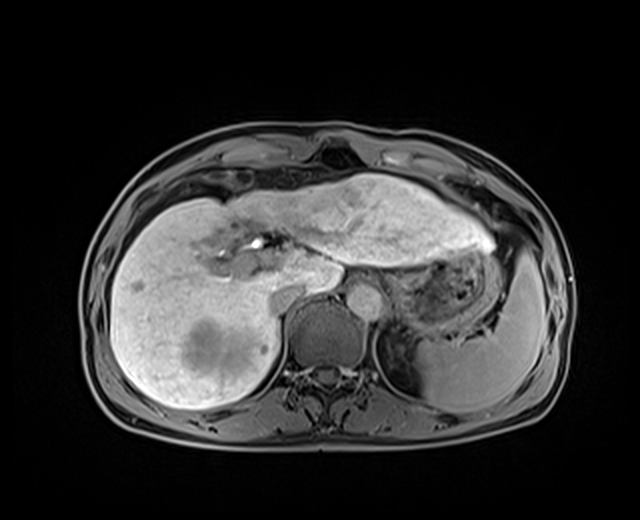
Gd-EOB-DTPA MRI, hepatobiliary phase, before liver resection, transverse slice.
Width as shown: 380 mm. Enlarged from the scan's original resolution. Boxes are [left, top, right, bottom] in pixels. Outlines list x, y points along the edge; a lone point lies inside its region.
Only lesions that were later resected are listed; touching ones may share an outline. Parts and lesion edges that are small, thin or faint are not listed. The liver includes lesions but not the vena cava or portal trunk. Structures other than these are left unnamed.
The liver lies at outline 354,172 381,172 429,188 479,220 495,249 403,267 342,263 333,289 270,291 267,309 277,318 281,347 259,385 223,405 170,407 124,375 110,347 110,290 122,256 146,224 178,202 223,204. The spleen occupies outline 526,258 533,262 543,292 543,323 533,365 501,397 471,409 452,409 430,399 424,385 424,366 418,357 422,346 441,346 453,352 495,332 510,301 518,266. Liver lesion 1 is seen at [180, 318, 267, 385], 53 mm across on this slice, darker than the surrounding parenchyma. Liver lesion 2 occupies [336, 184, 365, 209], 21 mm across on this slice.